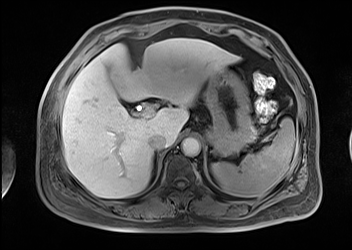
Gadoxetic acid (Gd-EOB-DTPA) enhanced liver MRI, hepatobiliary phase, transverse slice.
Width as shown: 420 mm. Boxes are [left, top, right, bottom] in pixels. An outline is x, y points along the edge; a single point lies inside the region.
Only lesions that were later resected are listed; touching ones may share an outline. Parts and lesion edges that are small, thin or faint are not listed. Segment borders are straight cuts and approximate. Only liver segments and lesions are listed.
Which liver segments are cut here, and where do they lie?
Segment I is seen at outline 179,107 183,108 187,112 188,118 181,126 174,142 165,147 166,139 159,133 151,133 148,120 162,108. Segment III: outline 171,38 204,40 233,55 241,57 241,59 223,66 213,76 199,86 195,95 196,96 189,105 181,107 165,98 151,96 143,70 144,52 146,49 152,43. Segment IV occupies outline 117,43 122,43 126,46 133,69 142,69 150,95 136,100 130,100 100,56 103,52. Segment V occupies outline 99,55 129,99 128,100 117,95 118,101 132,119 147,121 150,135 146,139 139,140 63,147 62,116 65,101 77,75. Segment VI is seen at outline 147,139 146,143 151,151 148,177 144,186 128,197 102,197 92,192 71,172 65,158 65,152 63,148.
This slice passes through no resected lesion.